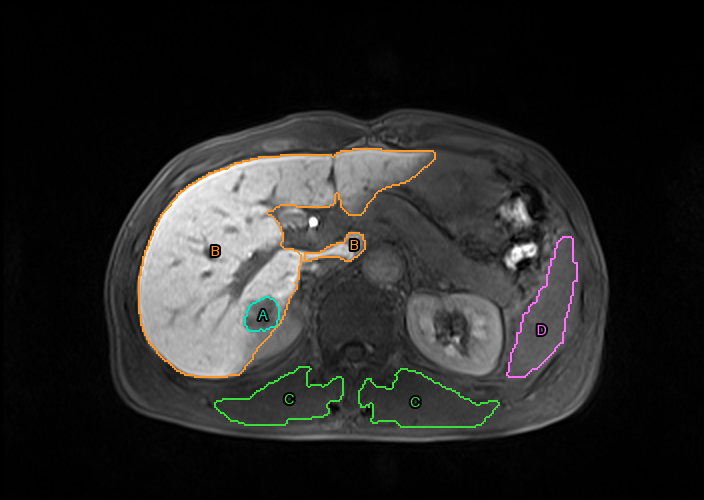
Liver MRI in the hepatobiliary phase after gadoxetic acid, axial slice, with lettered outlines.
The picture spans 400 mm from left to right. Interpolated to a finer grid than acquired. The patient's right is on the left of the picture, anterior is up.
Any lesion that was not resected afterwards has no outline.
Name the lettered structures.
A: hepatic lesion (later resected)
B: liver
C: paraspinal muscle group (erector spinae)
D: spleen